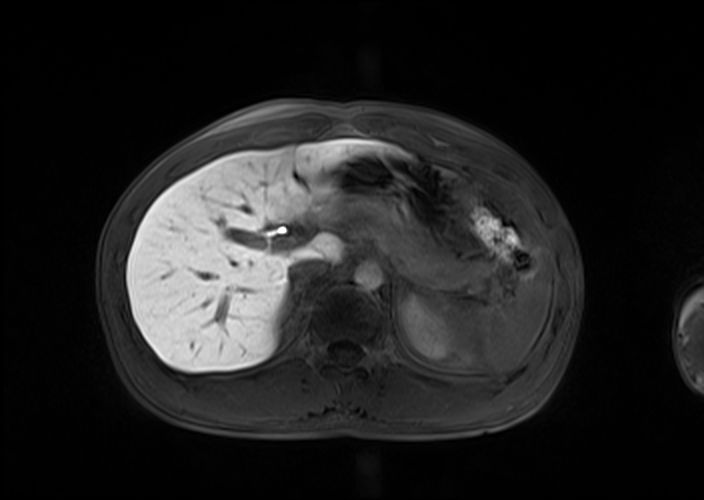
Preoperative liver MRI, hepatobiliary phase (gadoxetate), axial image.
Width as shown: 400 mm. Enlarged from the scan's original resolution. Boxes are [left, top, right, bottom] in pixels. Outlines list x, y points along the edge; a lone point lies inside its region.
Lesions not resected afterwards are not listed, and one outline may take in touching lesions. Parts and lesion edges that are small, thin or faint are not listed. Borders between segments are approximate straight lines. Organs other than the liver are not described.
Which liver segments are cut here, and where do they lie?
Segment I occupies [288, 232, 345, 263]. Segment III lies at outline 330,138 391,142 405,150 411,159 408,161 401,155 388,153 364,155 340,163 333,170 333,179 339,182 335,197 321,209 314,209 310,203 310,188 296,171 296,148 302,142. Segment IV occupies outline 296,142 299,145 295,148 295,181 309,194 309,205 307,217 295,225 260,229 198,171 200,166 232,152 283,148. Segment VII: [126, 272, 285, 373]. Segment VIII lies at outline 190,170 197,170 289,254 289,267 285,273 126,271 128,252 142,216 172,178.
No resected lesion lies on this slice.